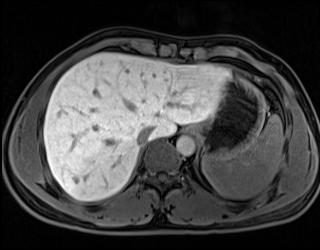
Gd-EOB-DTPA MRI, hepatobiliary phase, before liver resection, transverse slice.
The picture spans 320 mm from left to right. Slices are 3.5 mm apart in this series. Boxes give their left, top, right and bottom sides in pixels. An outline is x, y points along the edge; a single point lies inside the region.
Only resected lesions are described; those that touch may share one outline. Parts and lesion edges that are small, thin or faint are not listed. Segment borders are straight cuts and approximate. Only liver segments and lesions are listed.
Findings:
- Couinaud segment I: outline (155, 116) (163, 116) (172, 121) (176, 125) (175, 131) (167, 136) (157, 137) (152, 140) (148, 139) (153, 129) (147, 124) (147, 121)
- Couinaud segment II: outline (169, 64) (211, 64) (228, 70) (230, 76) (223, 86) (221, 97) (212, 114) (202, 120) (183, 124) (176, 124) (172, 120) (161, 115)
- Couinaud segment IV: outline (98, 53) (119, 53) (167, 63) (166, 85) (160, 115) (155, 115) (146, 120) (93, 60) (91, 57)
- Couinaud segment VII: outline (129, 139) (136, 139) (138, 146) (134, 165) (125, 183) (108, 196) (94, 200) (77, 199) (62, 187) (52, 173) (47, 158) (45, 143) (84, 143)
- Couinaud segment VIII: outline (89, 57) (143, 117) (147, 125) (141, 129) (136, 138) (84, 142) (45, 142) (44, 124) (47, 108) (57, 83) (73, 66)
- Liver lesion 1: outline (56, 158) (58, 158) (59, 159) (59, 161) (58, 162) (56, 162) (55, 161) (55, 159); located in Couinaud segment VII; measuring 5 mm on this slice
- Liver lesion 2: outline (76, 175) (76, 176) (80, 180) (80, 182) (79, 183) (77, 183) (76, 184) (75, 183) (75, 182) (72, 179) (71, 179) (71, 178) (72, 177) (73, 177) (74, 176) (75, 176); in Couinaud segment VII; measuring 11 mm on this slice